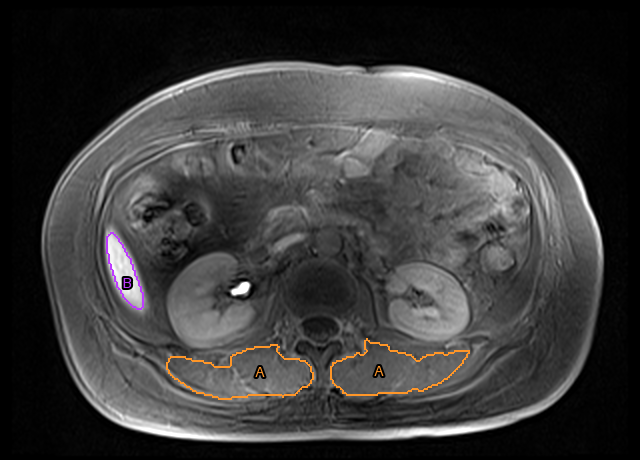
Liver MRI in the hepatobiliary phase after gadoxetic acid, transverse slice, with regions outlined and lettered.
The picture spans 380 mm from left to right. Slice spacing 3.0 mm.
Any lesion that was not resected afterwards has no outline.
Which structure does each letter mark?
A: paraspinal musculature
B: liver